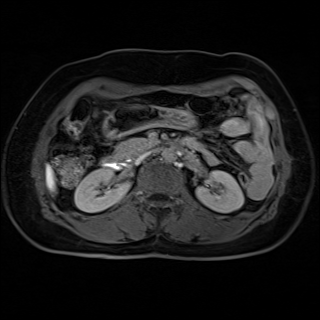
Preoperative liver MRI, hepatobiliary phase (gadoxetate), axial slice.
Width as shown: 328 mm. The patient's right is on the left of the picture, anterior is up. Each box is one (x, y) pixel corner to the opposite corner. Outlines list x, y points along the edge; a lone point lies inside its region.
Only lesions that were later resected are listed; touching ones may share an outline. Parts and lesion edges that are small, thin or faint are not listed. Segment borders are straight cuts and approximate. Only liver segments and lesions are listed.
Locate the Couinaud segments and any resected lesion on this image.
Segment VI lies at (46, 175) to (55, 193).
This slice passes through no resected lesion.